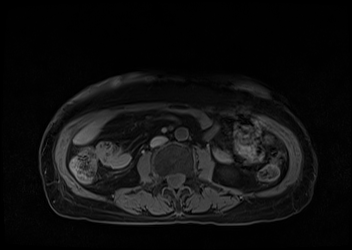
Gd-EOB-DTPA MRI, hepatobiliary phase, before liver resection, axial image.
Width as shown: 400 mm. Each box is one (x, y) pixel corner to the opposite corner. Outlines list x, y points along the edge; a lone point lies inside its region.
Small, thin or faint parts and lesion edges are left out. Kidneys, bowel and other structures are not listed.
The right paraspinal muscle group (erector spinae) is seen at (118, 191) to (172, 213). The left paraspinal muscle group (erector spinae) is seen at (187, 187) to (236, 211).